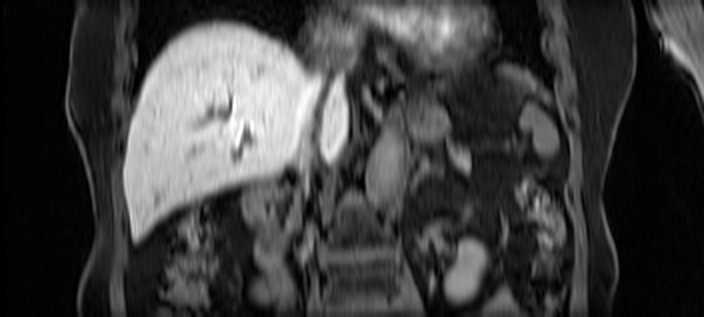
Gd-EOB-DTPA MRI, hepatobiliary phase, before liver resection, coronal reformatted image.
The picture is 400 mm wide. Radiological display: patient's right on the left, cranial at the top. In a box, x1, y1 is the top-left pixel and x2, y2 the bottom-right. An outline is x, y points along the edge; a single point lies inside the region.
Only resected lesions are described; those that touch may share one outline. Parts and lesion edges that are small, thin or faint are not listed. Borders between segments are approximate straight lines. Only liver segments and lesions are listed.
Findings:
- Segment 1: (330, 99)
- Segment 5: (164, 166)
- Segment 8: (220, 74)
No lesion that was later resected is cut by this slice.